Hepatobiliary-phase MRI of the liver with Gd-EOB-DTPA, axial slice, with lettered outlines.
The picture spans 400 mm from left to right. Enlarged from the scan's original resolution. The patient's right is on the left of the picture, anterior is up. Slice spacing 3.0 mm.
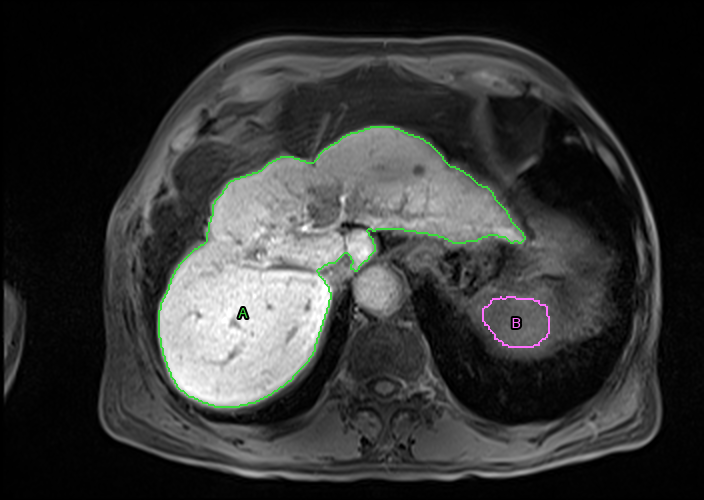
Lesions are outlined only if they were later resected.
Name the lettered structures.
A: liver
B: spleen